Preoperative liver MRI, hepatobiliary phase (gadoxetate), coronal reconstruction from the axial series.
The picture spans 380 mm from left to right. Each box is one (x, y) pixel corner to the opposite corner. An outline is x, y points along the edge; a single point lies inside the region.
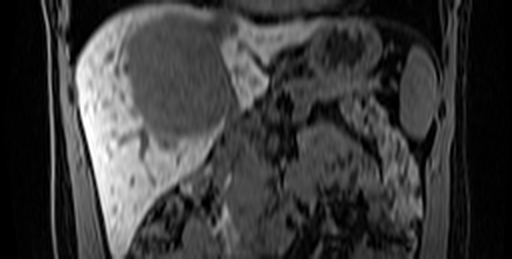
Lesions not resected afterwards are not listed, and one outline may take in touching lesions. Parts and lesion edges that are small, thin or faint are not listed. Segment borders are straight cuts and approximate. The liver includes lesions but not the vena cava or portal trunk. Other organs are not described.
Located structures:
- Liver: outline 142,0 187,0 198,11 210,8 207,27 214,40 225,40 222,29 237,28 241,20 256,28 291,20 337,23 278,48 261,65 265,91 247,108 231,90 227,120 203,160 153,199 125,253 114,258 76,74 98,29
- Spleen: outline 414,45 421,45 421,51 435,65 433,104 429,110 431,120 427,132 422,137 413,137 402,124 402,82
- Hepatic lesion: outline 157,8 184,8 189,13 185,19 217,45 233,78 221,124 202,141 157,141 130,99 134,82 124,71 122,45; located in segment VIII, extending into segment V; 104 mm across on this slice; hypointense relative to the liver